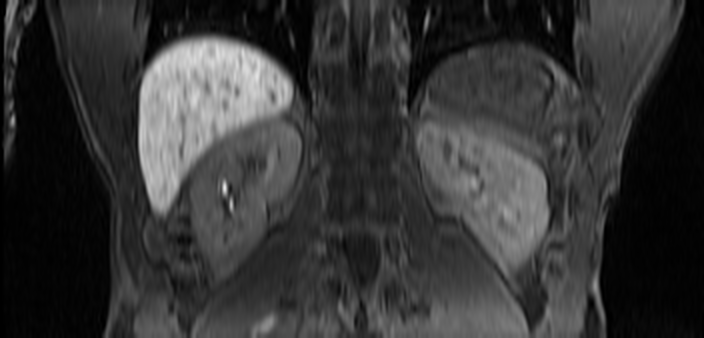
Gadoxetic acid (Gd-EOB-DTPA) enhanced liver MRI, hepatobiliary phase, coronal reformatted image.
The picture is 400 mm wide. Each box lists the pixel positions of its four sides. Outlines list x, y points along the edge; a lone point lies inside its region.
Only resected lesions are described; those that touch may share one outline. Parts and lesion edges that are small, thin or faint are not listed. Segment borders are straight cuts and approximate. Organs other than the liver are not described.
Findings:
- Couinaud segment VI: outline (138, 132) (227, 132) (227, 135) (212, 142) (197, 162) (189, 165) (189, 172) (181, 180) (179, 194) (167, 215) (153, 216) (136, 146)
- Couinaud segment VII: outline (189, 37) (220, 37) (223, 42) (246, 42) (249, 48) (257, 48) (263, 58) (278, 63) (291, 80) (293, 104) (282, 115) (257, 120) (254, 126) (239, 126) (236, 131) (138, 131) (140, 85) (146, 70) (164, 48)